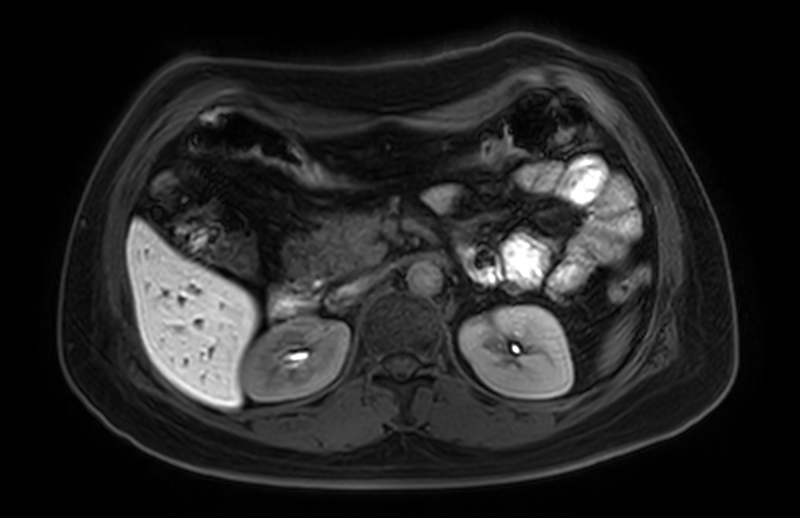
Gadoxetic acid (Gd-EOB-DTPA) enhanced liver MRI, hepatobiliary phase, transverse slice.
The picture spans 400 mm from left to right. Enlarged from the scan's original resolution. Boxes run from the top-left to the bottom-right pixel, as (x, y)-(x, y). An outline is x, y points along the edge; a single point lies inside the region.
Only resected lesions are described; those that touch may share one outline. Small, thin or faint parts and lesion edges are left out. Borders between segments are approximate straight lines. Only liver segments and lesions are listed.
{"segment V (right anterior section, inferior)": "outline (136, 220) (143, 222) (184, 260) (243, 290) (251, 303) (214, 305) (195, 301) (166, 301) (136, 307) (126, 259) (128, 232)", "segment VI (right posterior section, inferior)": "outline (166, 302) (251, 304) (255, 316) (253, 329) (237, 362) (237, 405) (216, 405) (192, 395) (166, 377) (152, 361) (142, 341) (136, 308)"}
This slice passes through no resected lesion.